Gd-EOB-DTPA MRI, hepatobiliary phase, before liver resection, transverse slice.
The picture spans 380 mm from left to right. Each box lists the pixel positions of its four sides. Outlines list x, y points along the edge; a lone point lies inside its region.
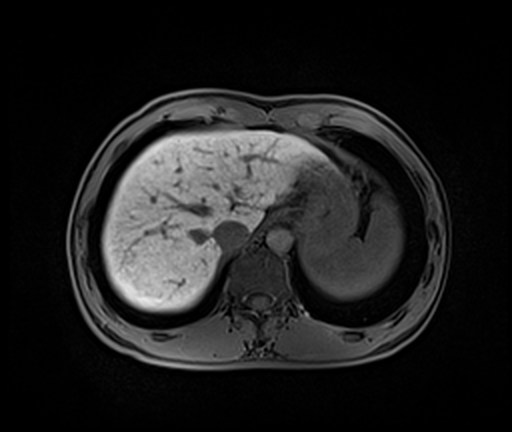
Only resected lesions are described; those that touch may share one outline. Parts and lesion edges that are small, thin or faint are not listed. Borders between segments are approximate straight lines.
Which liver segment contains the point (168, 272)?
Segment VII.
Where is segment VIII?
Outline (138, 158) (143, 158) (196, 204) (223, 221) (218, 223) (211, 233) (104, 235) (108, 208) (116, 188) (126, 170).
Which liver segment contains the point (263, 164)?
Segment II.
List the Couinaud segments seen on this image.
Segments I, II, IV, VII and VIII.
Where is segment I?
Outline (234, 204) (251, 204) (252, 206) (259, 206) (260, 208) (263, 208) (263, 217) (261, 218) (261, 221) (253, 229) (248, 229) (245, 225) (242, 225) (237, 221) (226, 221) (225, 219) (222, 219) (222, 216).
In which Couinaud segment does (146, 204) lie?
Segment VIII.